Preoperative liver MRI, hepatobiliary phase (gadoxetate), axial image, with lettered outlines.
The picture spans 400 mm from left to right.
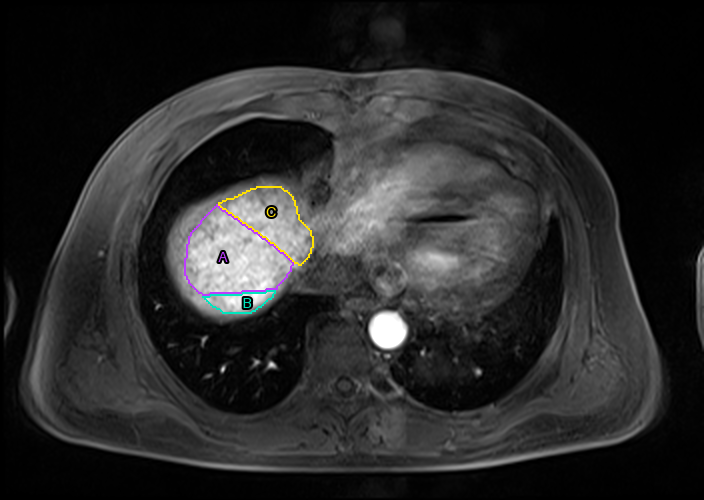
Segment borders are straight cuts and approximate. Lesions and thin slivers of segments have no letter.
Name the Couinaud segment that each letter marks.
A: segment VIII
B: segment VII
C: segment IV